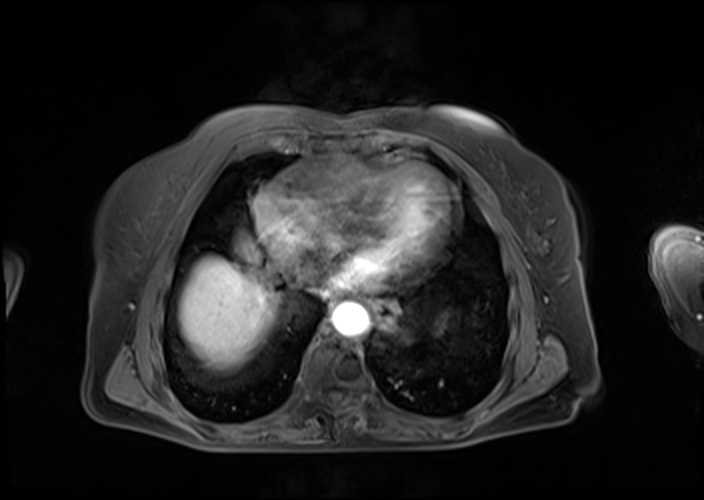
Hepatobiliary-phase MRI of the liver with Gd-EOB-DTPA, transverse slice.
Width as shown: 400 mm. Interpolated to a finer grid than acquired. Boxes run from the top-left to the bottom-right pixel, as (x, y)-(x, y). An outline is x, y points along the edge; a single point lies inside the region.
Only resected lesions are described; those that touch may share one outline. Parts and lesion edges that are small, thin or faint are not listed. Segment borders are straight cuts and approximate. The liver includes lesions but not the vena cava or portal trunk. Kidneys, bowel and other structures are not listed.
The liver occupies outline (208, 260) (219, 260) (231, 266) (265, 298) (263, 321) (255, 337) (243, 349) (229, 355) (208, 355) (196, 349) (186, 341) (186, 330) (180, 325) (180, 302) (192, 276) (200, 264).
No lesion that was later resected is cut by this slice.